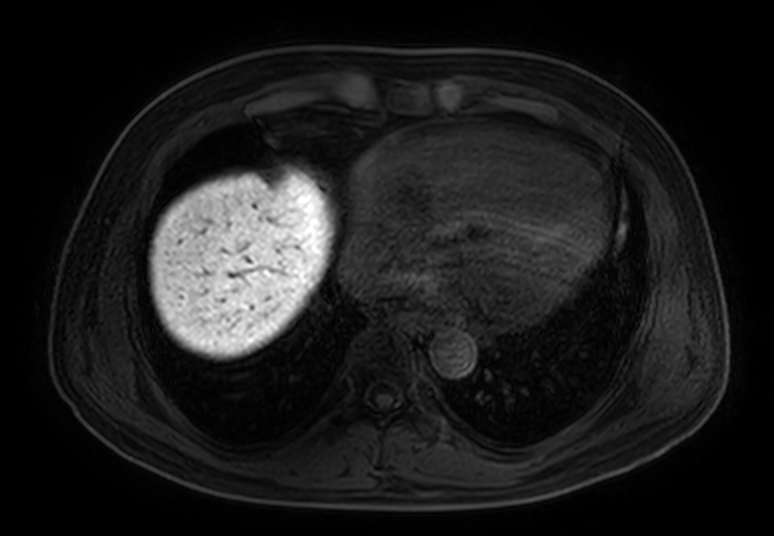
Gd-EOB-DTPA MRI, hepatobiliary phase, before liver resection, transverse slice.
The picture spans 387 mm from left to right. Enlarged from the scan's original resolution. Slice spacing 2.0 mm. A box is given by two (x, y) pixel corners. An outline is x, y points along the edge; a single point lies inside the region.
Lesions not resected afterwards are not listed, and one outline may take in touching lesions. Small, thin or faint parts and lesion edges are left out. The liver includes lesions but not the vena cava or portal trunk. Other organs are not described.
The liver is seen at (148, 160)-(341, 355).
No lesion that was later resected is cut by this slice.